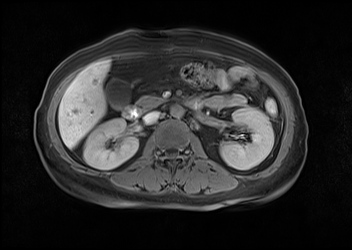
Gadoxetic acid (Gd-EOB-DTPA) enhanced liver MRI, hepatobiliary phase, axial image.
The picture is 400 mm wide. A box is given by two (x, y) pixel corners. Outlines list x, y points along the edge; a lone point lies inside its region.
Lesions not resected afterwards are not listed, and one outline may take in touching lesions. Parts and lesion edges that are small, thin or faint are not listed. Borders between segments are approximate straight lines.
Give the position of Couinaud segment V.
Outline (101, 58) (109, 58) (111, 61) (111, 65) (103, 79) (103, 92) (108, 110) (79, 143) (66, 144) (61, 135) (59, 126) (60, 101) (77, 75) (88, 65).
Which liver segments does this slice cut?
Couinaud segment V.
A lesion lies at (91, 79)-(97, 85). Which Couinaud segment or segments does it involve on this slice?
Couinaud segment V.
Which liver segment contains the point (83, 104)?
Couinaud segment V.